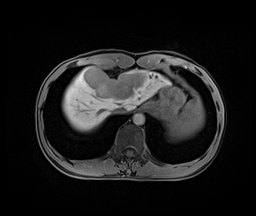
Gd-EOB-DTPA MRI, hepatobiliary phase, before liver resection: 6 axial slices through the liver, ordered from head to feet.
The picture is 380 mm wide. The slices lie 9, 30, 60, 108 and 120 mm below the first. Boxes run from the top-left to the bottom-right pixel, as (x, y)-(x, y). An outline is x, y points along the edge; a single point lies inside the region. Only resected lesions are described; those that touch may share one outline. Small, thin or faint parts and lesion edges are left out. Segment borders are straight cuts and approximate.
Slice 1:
Shows the liver. Hepatic lesion at (83, 68)-(146, 99), measuring 95 mm on this slice, darker than the surrounding parenchyma.
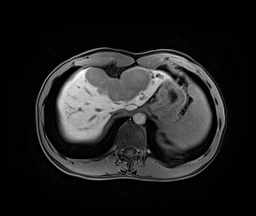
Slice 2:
Shows the liver. Hepatic lesion at (85, 68)-(149, 100), 97 mm across on this slice, darker than the surrounding parenchyma.
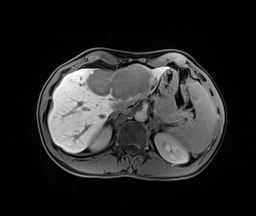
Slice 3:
Shows the liver. Hepatic lesion at (87, 64)-(150, 99), 96 mm across on this slice, hypointense relative to the liver.
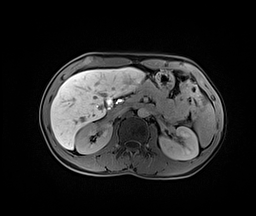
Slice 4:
Shows the liver.
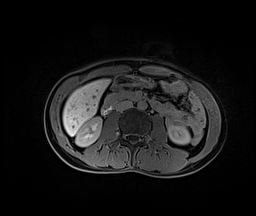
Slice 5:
Shows segments 5 and 6.
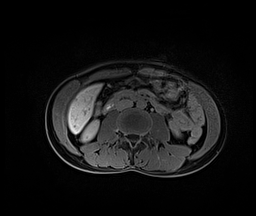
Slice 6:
Shows the liver.
Impression: hepatic lesion, up to 100 mm across; later resected. Pathology result on record: malignant liver tumor, subtype not specified.